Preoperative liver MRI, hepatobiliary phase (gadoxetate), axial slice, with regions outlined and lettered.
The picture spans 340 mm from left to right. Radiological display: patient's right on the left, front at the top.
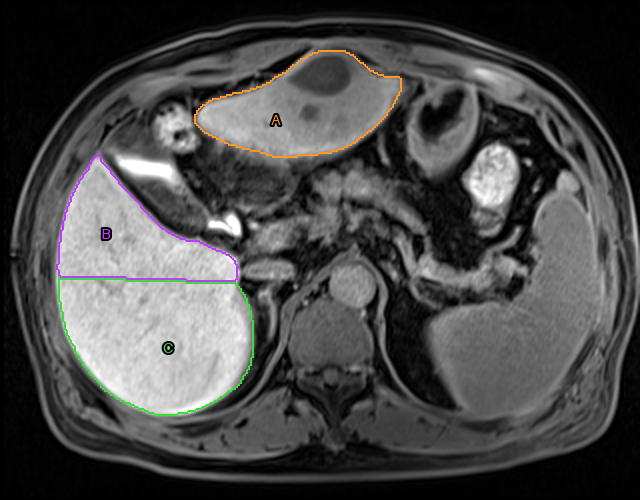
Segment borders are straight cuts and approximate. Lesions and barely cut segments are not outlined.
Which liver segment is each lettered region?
A: segment III
B: segment V
C: segment VI